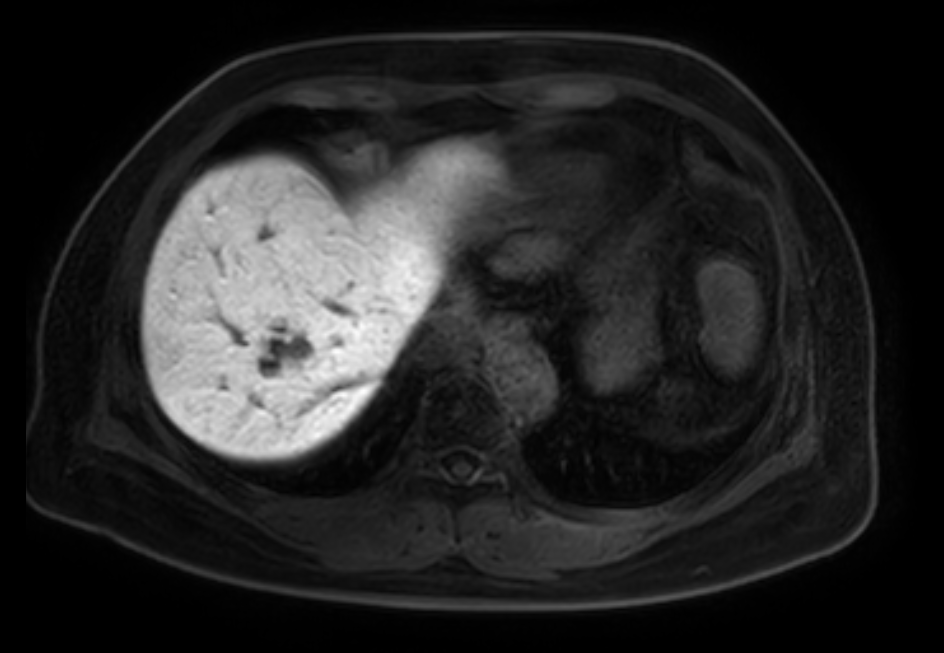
Hepatobiliary-phase MRI of the liver with Gd-EOB-DTPA, axial image.
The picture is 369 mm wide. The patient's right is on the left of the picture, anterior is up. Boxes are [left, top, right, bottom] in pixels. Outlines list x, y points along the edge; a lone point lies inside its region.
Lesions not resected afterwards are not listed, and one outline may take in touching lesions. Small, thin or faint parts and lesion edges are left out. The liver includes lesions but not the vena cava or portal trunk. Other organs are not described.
The liver lies at [143, 143, 493, 457]. Spleen: [697, 261, 760, 369]. The lesion occupies [259, 333, 312, 378] and [270, 317, 287, 331], longest diameter 24 mm here (largest piece), hypointense relative to the liver.